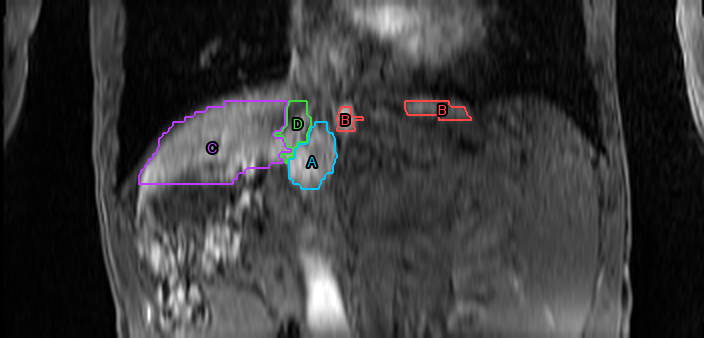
Preoperative liver MRI, hepatobiliary phase (gadoxetate), coronal reformat, with lettered outlines.
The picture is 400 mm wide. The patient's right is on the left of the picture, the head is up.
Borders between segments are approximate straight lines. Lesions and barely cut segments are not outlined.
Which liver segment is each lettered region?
A: segment I (caudate lobe)
B: segment II (left lateral section, superior)
C: segment VIII (right anterior section, superior)
D: segment IV (left medial section)